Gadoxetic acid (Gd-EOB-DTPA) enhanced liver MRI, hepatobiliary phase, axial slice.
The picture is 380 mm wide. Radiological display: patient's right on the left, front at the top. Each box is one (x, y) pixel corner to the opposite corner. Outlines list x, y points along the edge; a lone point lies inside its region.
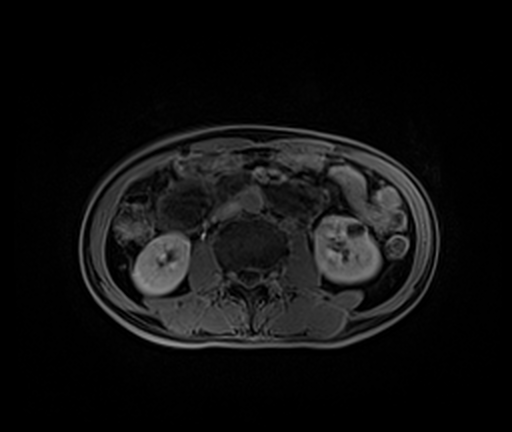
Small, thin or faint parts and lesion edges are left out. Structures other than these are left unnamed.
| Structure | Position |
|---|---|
| right paraspinal muscle group | (160, 282) to (249, 333) |
| left paraspinal muscle group | (256, 290) to (347, 337) |